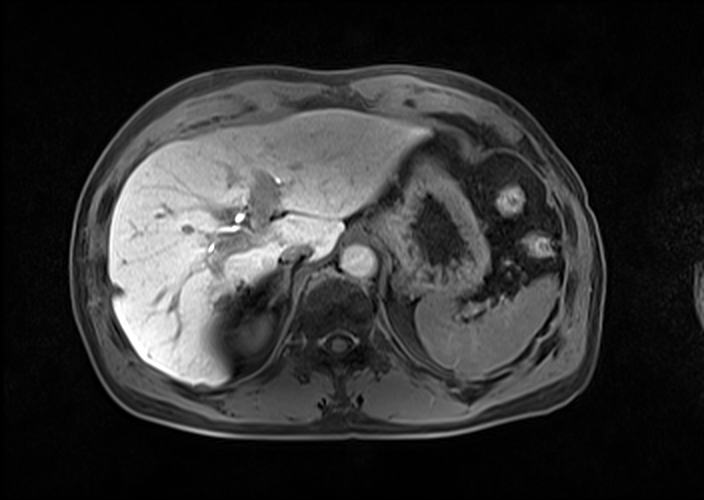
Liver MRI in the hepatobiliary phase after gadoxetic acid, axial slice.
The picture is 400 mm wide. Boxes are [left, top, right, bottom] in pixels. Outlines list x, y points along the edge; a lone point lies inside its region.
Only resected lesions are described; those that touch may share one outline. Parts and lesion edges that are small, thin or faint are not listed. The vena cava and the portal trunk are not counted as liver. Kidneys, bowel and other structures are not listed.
The liver occupies outline 308,110 353,110 427,128 429,137 401,158 371,203 341,220 343,231 331,251 310,259 311,247 290,247 263,279 231,294 217,316 215,334 217,349 229,364 225,381 198,389 148,365 128,343 110,299 108,238 128,174 158,148 187,142 198,132 279,122. The spleen lies at outline 548,276 555,278 555,285 545,319 527,345 505,361 471,371 442,365 418,337 416,312 422,300 445,300 450,322 471,324 492,308 513,304 520,292.
This slice passes through no resected lesion.